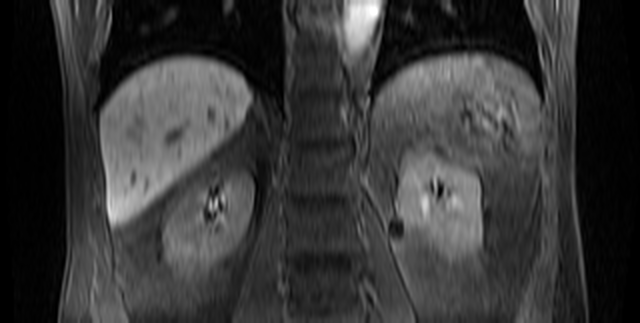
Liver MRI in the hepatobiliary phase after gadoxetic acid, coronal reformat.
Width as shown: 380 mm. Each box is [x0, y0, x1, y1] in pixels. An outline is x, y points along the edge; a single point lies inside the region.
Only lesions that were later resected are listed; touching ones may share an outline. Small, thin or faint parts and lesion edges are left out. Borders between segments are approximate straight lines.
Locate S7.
Outline 174,56 197,56 199,61 219,61 229,71 237,71 243,77 249,100 112,100 122,82 128,81 136,71 152,66 154,61 172,61.
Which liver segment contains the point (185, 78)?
S7.
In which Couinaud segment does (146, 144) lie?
S6.
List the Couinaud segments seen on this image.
S6 and S7.